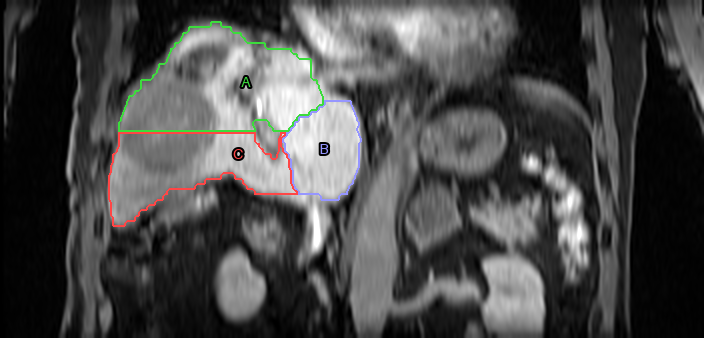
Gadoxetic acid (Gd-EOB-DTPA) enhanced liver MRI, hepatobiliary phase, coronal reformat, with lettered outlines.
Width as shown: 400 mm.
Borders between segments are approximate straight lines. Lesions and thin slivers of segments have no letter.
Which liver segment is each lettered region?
A: Couinaud segment VIII
B: Couinaud segment I
C: Couinaud segment V